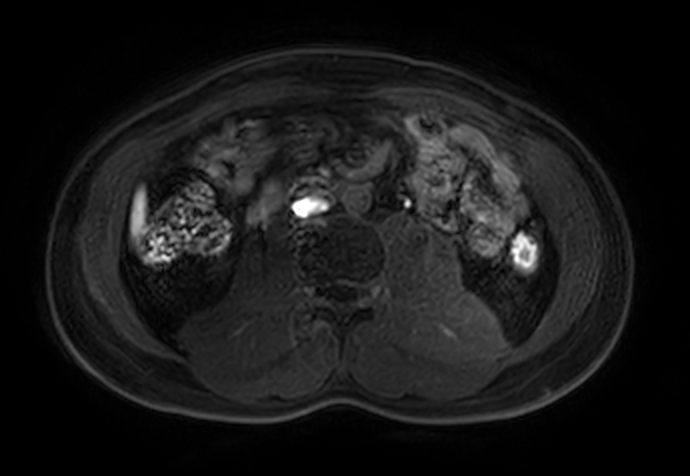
Gadoxetic acid (Gd-EOB-DTPA) enhanced liver MRI, hepatobiliary phase, axial slice.
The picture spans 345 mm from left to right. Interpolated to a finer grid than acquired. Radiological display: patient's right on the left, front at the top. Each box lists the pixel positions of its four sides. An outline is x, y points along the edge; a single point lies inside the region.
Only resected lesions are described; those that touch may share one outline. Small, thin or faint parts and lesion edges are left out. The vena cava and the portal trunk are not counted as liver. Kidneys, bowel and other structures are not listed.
The right paraspinal muscle group occupies left=192, top=314, right=333, bottom=399. The left paraspinal muscle group is seen at left=350, top=308, right=491, bottom=399.
No lesion that was later resected is cut by this slice.